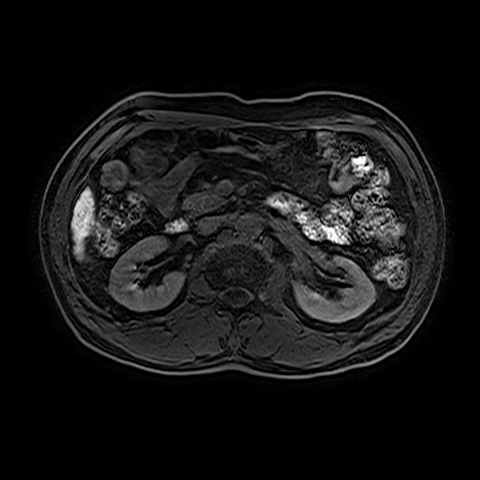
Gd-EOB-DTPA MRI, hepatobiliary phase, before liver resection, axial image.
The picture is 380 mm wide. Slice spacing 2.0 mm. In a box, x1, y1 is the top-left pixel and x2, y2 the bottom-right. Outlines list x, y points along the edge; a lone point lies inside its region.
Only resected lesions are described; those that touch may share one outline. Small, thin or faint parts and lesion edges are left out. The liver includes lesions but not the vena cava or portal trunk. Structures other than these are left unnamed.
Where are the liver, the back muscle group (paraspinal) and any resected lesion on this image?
The liver lies at outline 86,190 89,191 92,199 92,215 86,233 81,240 82,249 79,256 75,252 76,241 72,221 76,204. Right back muscle group (paraspinal): outline 202,306 207,306 211,313 218,317 226,316 231,323 228,333 217,337 220,344 217,350 190,357 165,358 146,354 128,341 128,335 169,324 184,313. The left back muscle group (paraspinal) lies at outline 261,313 284,316 302,330 332,339 345,348 336,357 305,365 278,362 269,357 252,354 248,347 250,339 238,329 238,325 241,320.
No lesion that was later resected is cut by this slice.